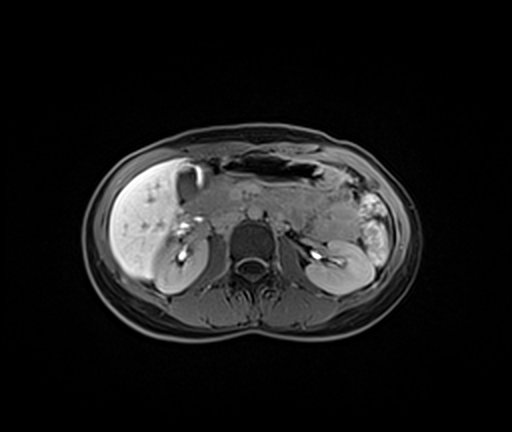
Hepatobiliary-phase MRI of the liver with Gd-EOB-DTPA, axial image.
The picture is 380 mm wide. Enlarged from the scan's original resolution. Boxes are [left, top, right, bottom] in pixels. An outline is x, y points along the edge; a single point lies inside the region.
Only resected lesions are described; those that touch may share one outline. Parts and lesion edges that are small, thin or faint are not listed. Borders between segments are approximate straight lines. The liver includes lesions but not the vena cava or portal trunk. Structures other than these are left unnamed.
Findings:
- Liver: [110, 160, 177, 277]
- Right paraspinal muscle group (erector spinae): [170, 288, 247, 327]
- Left paraspinal muscle group (erector spinae): [260, 288, 337, 325]